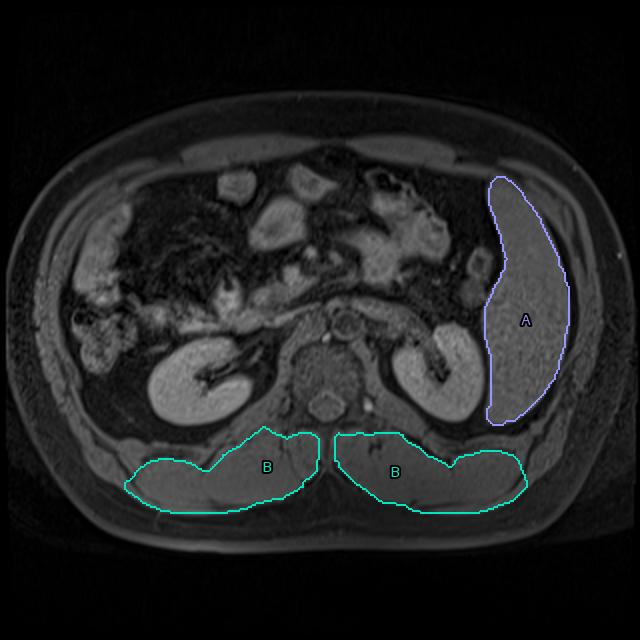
Liver MRI in the hepatobiliary phase after gadoxetic acid, axial image, with lettered outlines.
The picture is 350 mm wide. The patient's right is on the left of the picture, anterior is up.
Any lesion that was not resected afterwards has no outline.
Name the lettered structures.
A: spleen
B: back muscle group (paraspinal)